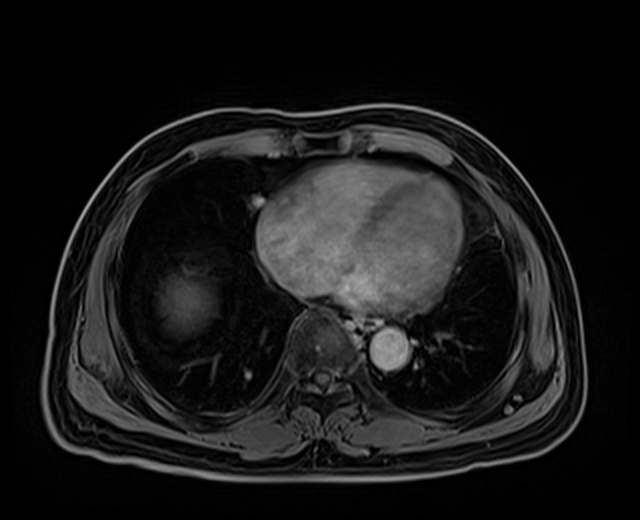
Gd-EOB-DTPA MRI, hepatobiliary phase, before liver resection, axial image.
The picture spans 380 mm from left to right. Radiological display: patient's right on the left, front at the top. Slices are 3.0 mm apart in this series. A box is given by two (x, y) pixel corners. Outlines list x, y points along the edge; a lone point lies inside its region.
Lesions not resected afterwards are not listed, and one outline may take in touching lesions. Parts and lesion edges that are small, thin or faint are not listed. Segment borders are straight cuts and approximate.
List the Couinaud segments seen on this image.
Segments VII and VIII.